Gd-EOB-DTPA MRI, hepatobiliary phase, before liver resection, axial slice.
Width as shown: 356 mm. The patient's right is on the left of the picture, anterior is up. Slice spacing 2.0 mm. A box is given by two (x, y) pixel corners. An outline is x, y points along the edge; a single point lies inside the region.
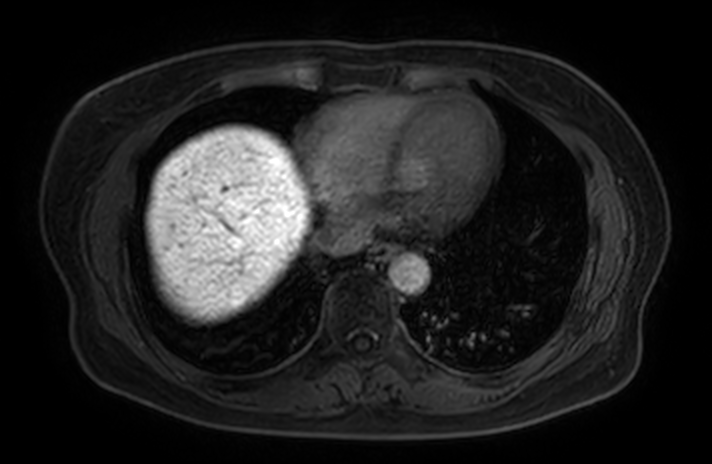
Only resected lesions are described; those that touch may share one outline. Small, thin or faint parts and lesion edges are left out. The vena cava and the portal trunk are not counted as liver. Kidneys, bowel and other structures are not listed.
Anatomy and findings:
- Liver: (148, 128)-(305, 319)
This slice passes through no resected lesion.